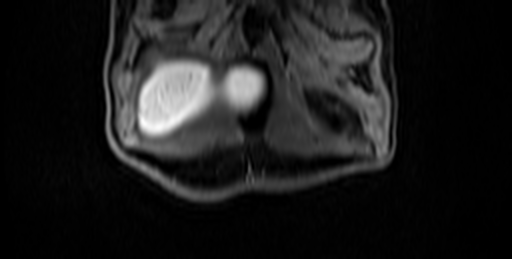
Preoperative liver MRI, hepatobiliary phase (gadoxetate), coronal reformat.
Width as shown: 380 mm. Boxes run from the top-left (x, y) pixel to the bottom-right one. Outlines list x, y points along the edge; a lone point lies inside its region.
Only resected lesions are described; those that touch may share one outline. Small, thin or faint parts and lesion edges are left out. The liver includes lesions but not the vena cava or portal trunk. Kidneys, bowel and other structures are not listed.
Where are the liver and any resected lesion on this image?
The liver occupies outline 148,57 209,61 213,69 209,83 216,88 224,65 249,61 265,69 271,83 263,99 253,102 259,106 255,116 203,116 187,128 177,124 176,133 143,133 138,106 142,90 150,87 152,65 146,63.